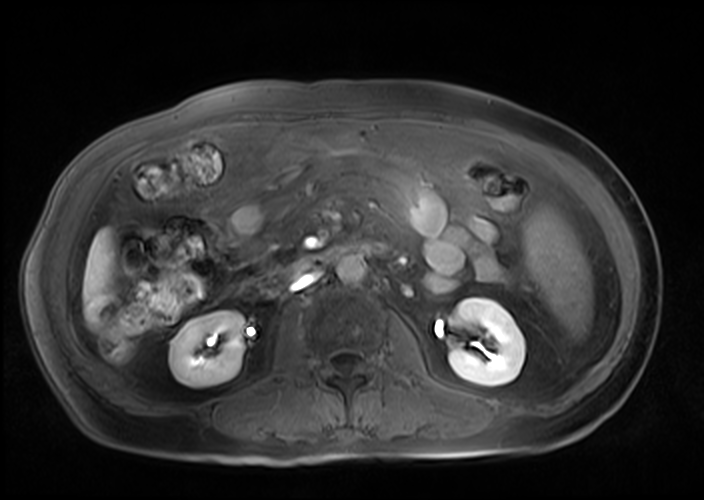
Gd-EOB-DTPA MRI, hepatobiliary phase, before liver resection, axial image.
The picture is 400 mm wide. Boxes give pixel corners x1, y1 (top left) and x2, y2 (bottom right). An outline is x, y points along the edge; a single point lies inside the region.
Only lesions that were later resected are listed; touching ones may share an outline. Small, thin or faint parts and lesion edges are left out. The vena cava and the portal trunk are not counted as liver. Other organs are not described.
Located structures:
- Liver: outline 104,228 111,230 113,261 109,268 109,277 105,286 107,299 99,312 97,327 92,327 84,317 82,286 84,285 84,274 86,273 88,246 96,237 96,234
- Spleen: outline 546,208 561,212 585,252 593,317 587,331 581,335 564,323 524,253 524,234
- Right paraspinal muscle group (erector spinae): outline 284,386 309,386 337,394 341,421 337,425 324,425 315,437 296,437 295,441 284,441 283,437 273,433 236,435 214,423 214,406 226,396 273,392
- Left paraspinal muscle group (erector spinae): (391, 410)
This slice passes through no resected lesion.